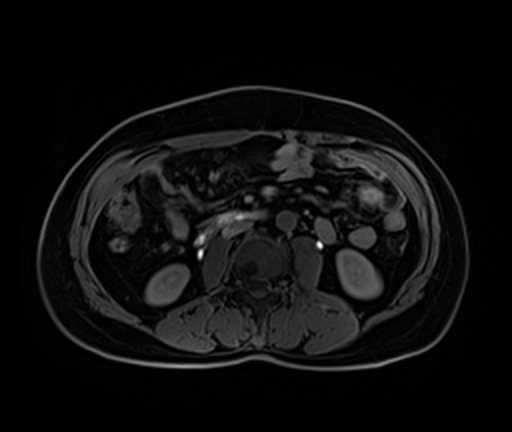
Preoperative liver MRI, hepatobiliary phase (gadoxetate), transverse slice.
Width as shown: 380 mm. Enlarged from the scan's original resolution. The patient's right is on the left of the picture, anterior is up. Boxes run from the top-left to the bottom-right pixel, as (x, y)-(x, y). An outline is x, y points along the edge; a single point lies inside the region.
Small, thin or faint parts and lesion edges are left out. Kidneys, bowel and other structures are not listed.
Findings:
- Right paraspinal muscle group: (156, 304)-(251, 351)
- Left paraspinal muscle group: (274, 304)-(357, 353)